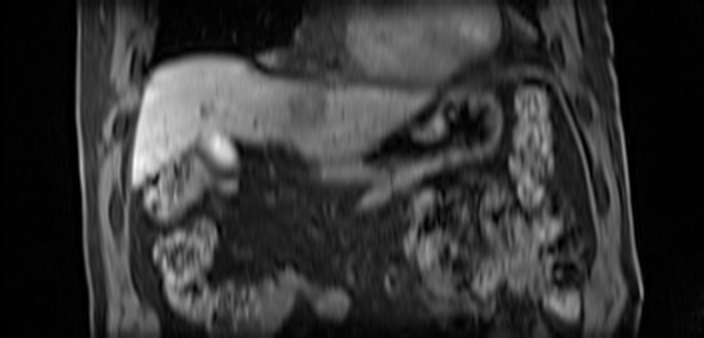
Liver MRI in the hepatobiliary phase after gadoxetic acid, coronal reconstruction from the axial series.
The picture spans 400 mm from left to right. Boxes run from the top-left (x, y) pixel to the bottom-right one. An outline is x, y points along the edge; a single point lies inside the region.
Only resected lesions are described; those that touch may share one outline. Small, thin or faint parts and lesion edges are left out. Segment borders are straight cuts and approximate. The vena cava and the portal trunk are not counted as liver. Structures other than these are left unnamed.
The liver lies at outline 212,54 238,58 257,74 311,85 323,95 344,85 433,93 409,120 369,136 355,157 321,163 318,157 302,157 295,142 251,147 238,136 195,136 149,173 144,184 133,184 136,122 154,70 179,58. Focal liver lesion: (286, 90) to (323, 131), in S2 and S4, measuring 28 mm on this slice, darker than the surrounding parenchyma.